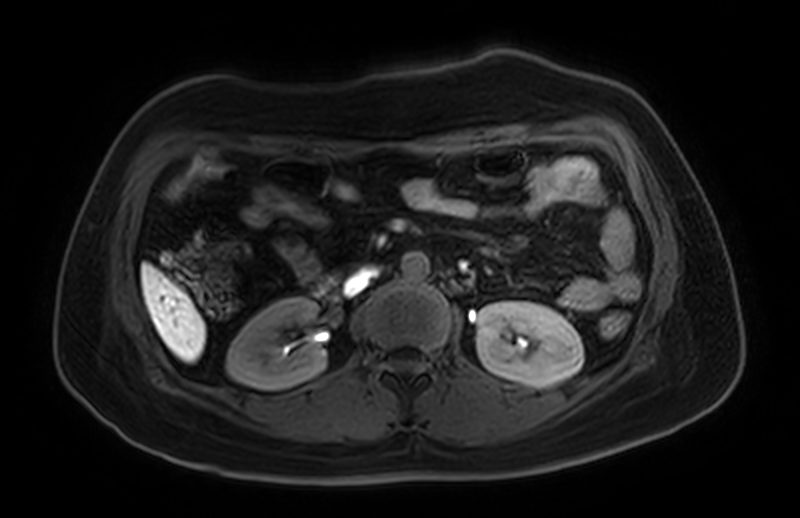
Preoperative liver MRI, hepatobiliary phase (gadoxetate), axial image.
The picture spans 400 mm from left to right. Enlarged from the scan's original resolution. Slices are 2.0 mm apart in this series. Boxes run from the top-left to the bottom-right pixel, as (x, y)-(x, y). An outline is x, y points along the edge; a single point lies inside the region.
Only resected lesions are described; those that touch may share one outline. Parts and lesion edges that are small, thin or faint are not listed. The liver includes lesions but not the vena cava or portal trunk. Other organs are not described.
The liver is seen at outline (144, 264) (155, 268) (170, 284) (183, 292) (189, 298) (193, 309) (199, 314) (205, 328) (205, 337) (203, 347) (197, 357) (193, 359) (180, 357) (160, 335) (144, 295) (142, 285) (142, 266). The right back muscle group (paraspinal) lies at outline (342, 378) (365, 382) (364, 406) (372, 405) (372, 382) (393, 392) (395, 405) (389, 410) (387, 425) (377, 435) (304, 435) (260, 419) (248, 407) (248, 396) (264, 402) (287, 402) (309, 394) (315, 400). The left back muscle group (paraspinal) occupies outline (454, 382) (477, 382) (504, 406) (554, 392) (563, 392) (565, 397) (529, 427) (466, 441) (432, 433) (426, 429) (428, 422) (418, 421) (414, 415) (414, 404) (420, 394) (435, 388) (445, 400).
No resected lesion lies on this slice.